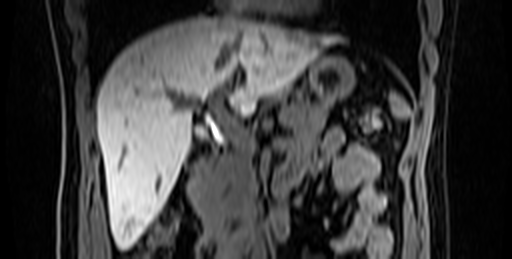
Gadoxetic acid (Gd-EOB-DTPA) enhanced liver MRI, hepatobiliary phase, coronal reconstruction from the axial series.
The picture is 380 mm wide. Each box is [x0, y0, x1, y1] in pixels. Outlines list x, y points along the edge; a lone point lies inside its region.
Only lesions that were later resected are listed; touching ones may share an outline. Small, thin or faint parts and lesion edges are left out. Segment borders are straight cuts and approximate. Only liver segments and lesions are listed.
{"segment I (caudate lobe)": "outline 239,81 244,81 257,94 255,108 249,116 242,116 228,99", "segment II (left lateral section, superior)": "outline 239,24 262,24 264,28 298,32 300,36 336,36 337,39 334,44 326,44 296,76 244,76 240,59", "segment III (left lateral section, inferior)": "outline 244,77 293,77 293,79 276,92 269,92 266,96 258,96 246,83", "segment IV (left medial section)": "outline 223,20 232,20 239,29 239,59 241,61 241,68 222,84 222,69 220,67 218,57 222,55 222,49 220,47 220,37 222,33 220,29 222,27", "segment V (right anterior section, inferior)": "outline 98,101 172,101 176,109 191,110 191,140 171,189 161,209 153,215 151,221 143,227 126,250 120,249 110,225 106,167 98,136", "segment VIII (right anterior section, superior)": "outline 193,16 212,16 221,21 221,55 217,57 221,84 218,88 203,99 200,96 173,96 171,100 98,100 110,65 128,45 147,32 155,32 163,24 191,20"}
No lesion that was later resected is cut by this slice.